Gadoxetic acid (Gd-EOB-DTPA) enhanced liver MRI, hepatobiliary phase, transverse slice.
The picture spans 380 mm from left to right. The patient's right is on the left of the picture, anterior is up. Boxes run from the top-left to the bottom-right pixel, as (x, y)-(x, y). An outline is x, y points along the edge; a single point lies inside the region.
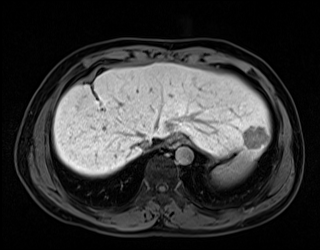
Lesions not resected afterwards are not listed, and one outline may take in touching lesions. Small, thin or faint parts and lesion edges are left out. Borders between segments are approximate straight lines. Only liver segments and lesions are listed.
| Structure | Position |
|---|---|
| Couinaud segment II | outline (155, 63) (172, 63) (238, 78) (261, 99) (266, 108) (269, 123) (268, 143) (255, 156) (252, 156) (245, 147) (219, 156) (198, 146) (182, 131) (173, 131) (163, 137) (153, 136) (159, 105) (156, 74) (152, 64) |
| Couinaud segment IV | outline (148, 65) (152, 65) (154, 69) (158, 93) (158, 105) (152, 136) (143, 136) (102, 103) (92, 85) (99, 75) (108, 70) (116, 68) (142, 67) |
| Couinaud segment VII | outline (54, 132) (143, 137) (136, 144) (140, 149) (140, 153) (135, 157) (111, 172) (103, 174) (86, 174) (75, 170) (61, 159) (56, 149) |
| Couinaud segment VIII | outline (77, 85) (91, 85) (101, 103) (142, 136) (54, 131) (54, 121) (58, 105) (64, 95) (71, 88) |
| focal liver lesion | outline (251, 124) (254, 125) (256, 128) (264, 125) (266, 133) (269, 136) (268, 143) (264, 144) (259, 149) (247, 149) (243, 144) (242, 133); lying in Couinaud segment II; measuring 36 mm on this slice; hypointense relative to the liver |